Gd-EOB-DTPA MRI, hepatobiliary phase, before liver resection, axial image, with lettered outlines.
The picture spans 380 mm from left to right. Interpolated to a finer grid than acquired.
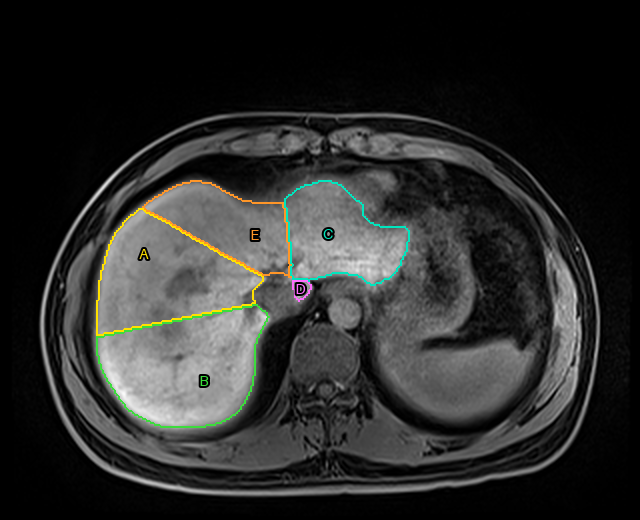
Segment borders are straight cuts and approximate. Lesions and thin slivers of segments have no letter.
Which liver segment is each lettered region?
A: Couinaud segment VIII
B: Couinaud segment VII
C: Couinaud segment II
D: Couinaud segment I
E: Couinaud segment IV